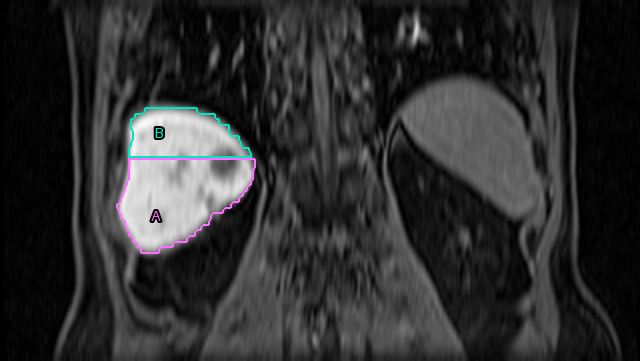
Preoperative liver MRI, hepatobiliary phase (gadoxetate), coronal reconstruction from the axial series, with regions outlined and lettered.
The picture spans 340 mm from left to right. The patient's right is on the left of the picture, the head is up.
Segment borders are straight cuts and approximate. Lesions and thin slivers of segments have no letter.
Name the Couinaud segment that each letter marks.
A: segment VI
B: segment VII